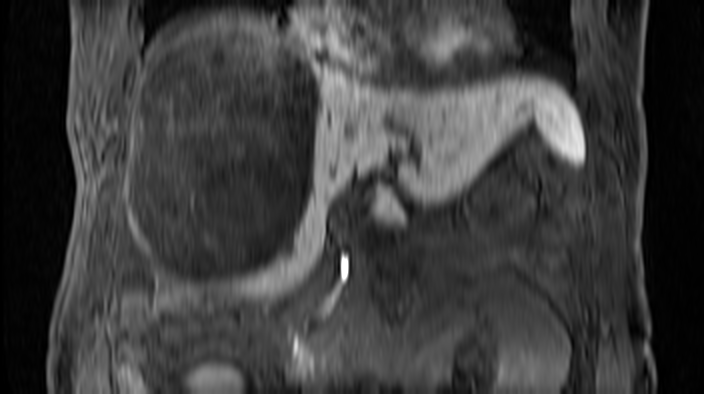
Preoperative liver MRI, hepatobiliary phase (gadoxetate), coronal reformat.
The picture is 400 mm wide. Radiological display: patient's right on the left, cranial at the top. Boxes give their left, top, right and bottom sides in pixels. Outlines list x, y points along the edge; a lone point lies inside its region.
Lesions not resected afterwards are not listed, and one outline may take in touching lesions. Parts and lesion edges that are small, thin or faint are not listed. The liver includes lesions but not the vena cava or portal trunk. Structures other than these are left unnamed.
The liver occupies outline (191, 6) (258, 6) (277, 19) (281, 37) (331, 74) (366, 80) (377, 92) (548, 80) (569, 93) (579, 112) (585, 164) (559, 159) (530, 117) (493, 149) (448, 208) (419, 208) (402, 189) (402, 161) (385, 153) (384, 165) (351, 178) (329, 198) (321, 257) (288, 294) (153, 307) (154, 278) (132, 238) (124, 201) (124, 161) (150, 38) and box left=374, top=185, right=409, bottom=227. The hepatic lesion occupies left=128, top=31, right=319, bottom=301, measuring 160 mm on this slice, hypointense relative to the liver.